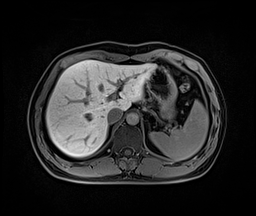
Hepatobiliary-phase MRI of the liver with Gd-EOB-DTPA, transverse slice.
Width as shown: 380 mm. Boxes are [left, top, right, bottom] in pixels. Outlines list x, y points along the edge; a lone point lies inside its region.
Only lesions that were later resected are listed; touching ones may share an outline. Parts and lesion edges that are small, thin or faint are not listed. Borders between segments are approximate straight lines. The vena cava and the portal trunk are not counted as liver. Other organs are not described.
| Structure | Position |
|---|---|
| liver | [46, 60, 155, 156] |
| spleen | outline 196,100 198,100 203,105 207,113 207,131 203,144 193,155 188,158 178,159 163,154 149,138 149,134 151,132 163,132 170,136 171,133 174,130 180,129 186,122 189,112 |
This slice passes through no resected lesion.